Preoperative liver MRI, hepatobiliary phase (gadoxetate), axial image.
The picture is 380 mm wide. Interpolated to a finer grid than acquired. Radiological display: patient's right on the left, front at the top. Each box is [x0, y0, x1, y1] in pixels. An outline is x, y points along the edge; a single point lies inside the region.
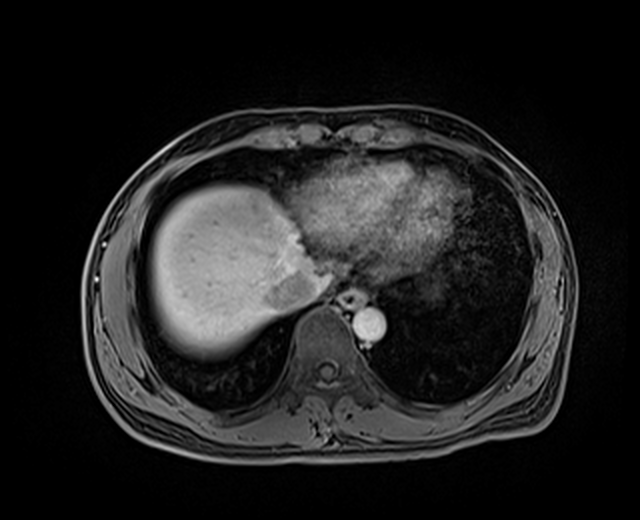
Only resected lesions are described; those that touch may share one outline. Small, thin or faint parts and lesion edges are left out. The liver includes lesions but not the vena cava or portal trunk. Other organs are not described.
Findings:
- Liver: [152, 186, 305, 353]
- Liver lesion: [246, 192, 269, 217]; measuring 16 mm on this slice